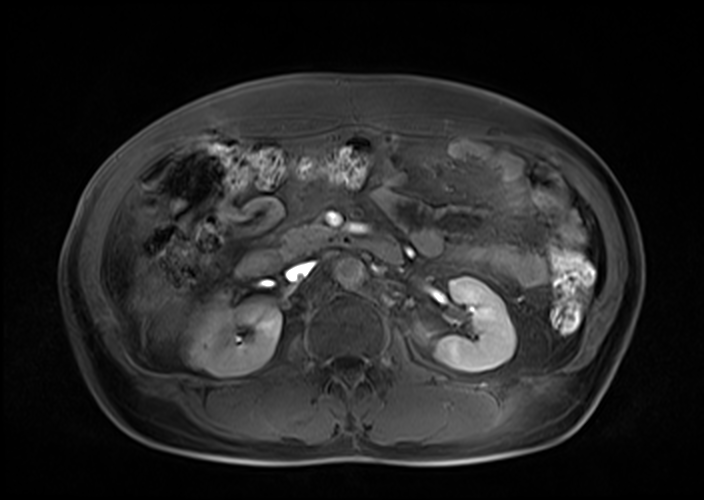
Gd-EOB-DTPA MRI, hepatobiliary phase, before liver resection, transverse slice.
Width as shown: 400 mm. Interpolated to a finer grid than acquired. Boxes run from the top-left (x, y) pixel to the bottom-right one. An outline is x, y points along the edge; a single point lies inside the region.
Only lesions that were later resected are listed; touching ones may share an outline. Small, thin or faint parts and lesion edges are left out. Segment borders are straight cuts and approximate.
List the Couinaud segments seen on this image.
Segment VI.
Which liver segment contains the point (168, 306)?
Segment VI (right posterior section, inferior).